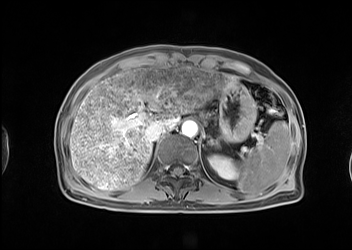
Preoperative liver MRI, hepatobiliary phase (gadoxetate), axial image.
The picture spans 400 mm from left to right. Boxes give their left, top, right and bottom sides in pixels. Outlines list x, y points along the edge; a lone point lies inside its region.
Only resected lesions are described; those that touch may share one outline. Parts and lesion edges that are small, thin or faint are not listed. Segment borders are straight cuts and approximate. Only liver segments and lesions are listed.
On this slice:
- S1: (169, 123)
- S3: (176, 90)
- S4: (128, 93)
- S5: (96, 128)
- S6: (121, 167)
No resected lesion lies on this slice.